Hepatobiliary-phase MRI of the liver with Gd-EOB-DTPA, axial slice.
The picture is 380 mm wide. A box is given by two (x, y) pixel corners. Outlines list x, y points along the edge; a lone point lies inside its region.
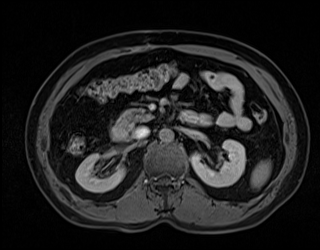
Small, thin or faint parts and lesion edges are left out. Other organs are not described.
The spleen lies at (252, 161)-(270, 186). Right paraspinal musculature: (85, 187)-(162, 220). The left paraspinal musculature is seen at outline (184, 185) (204, 196) (211, 202) (212, 207) (223, 205) (247, 208) (236, 219) (217, 226) (196, 225) (193, 221) (181, 221) (173, 213) (175, 208) (169, 207) (168, 198) (178, 192).